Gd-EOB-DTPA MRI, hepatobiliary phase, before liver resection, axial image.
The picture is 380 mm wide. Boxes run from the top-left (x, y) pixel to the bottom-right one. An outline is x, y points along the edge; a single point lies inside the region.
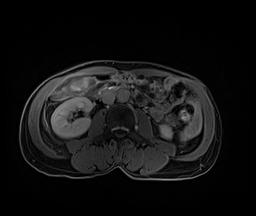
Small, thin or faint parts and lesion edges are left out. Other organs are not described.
The right paraspinal muscle group (erector spinae) lies at (71, 145) to (114, 172). Left paraspinal muscle group (erector spinae): (124, 144) to (168, 174).